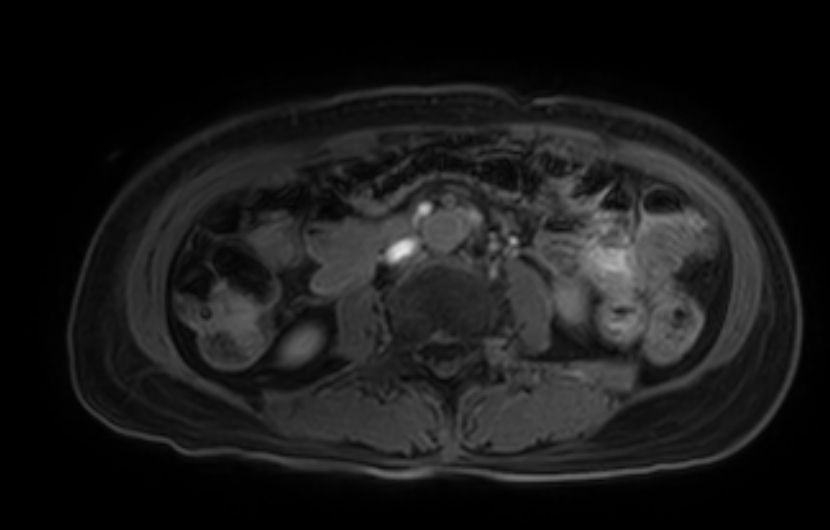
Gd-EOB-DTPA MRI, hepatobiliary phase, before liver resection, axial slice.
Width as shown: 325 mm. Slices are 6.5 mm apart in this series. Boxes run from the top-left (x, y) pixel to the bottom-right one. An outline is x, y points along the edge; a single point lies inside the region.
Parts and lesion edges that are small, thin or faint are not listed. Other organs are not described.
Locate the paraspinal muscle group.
The right paraspinal muscle group lies at outline 336,396 365,400 377,409 391,409 398,396 406,397 425,422 420,447 412,441 410,449 399,453 353,440 347,434 338,439 302,436 289,433 261,413 270,404 298,406. The left paraspinal muscle group occupies outline 551,383 575,384 606,395 606,414 558,439 550,433 520,448 494,450 490,440 469,447 464,428 490,397 508,400 522,393 532,397 540,385.